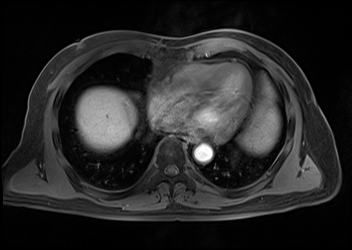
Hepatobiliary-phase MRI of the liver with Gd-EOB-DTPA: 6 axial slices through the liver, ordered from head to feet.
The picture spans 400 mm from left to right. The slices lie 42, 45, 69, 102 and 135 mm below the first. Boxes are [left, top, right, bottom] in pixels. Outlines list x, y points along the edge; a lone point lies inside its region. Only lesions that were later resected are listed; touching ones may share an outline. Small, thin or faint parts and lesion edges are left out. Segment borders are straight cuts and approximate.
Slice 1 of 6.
Seen here: segments VII and VIII.
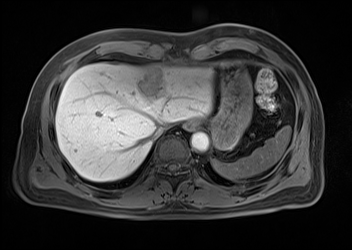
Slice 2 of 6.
Seen here: segments II, IV, VII and VIII. Focal liver lesion at [137, 66, 162, 96], located in segment IV, partly also segment II, longest diameter 36 mm here, darker than the surrounding parenchyma.
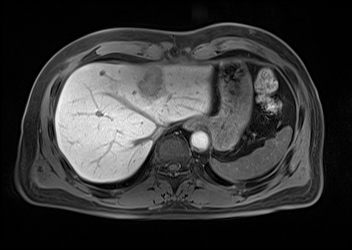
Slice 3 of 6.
Seen here: segments II, IV, VII and VIII. Focal liver lesion at [138, 66, 162, 96], located in segments II and IV, longest diameter 36 mm here, hypointense to the surrounding liver.
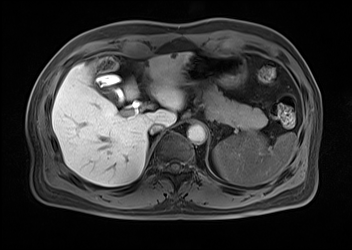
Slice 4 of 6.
Seen here: segments I, III, IV, V and VI.
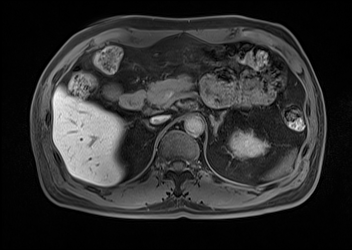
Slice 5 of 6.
Seen here: segments V and VI.
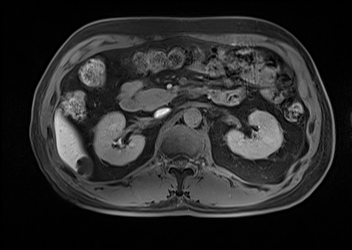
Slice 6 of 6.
Seen here: the liver.
Impression: focal liver lesion in segment IV, partly also segment II, up to 36 mm across; later resected. Histology of the resected specimen: intrahepatic cholangiocarcinoma.